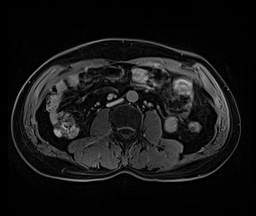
Hepatobiliary-phase MRI of the liver with Gd-EOB-DTPA, axial slice.
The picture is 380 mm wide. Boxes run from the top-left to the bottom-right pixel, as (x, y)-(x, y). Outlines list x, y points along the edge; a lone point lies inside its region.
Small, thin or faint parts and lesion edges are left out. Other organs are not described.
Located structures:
- Right paraspinal musculature: outline (101, 140) (107, 142) (109, 150) (112, 147) (111, 142) (120, 149) (120, 154) (116, 158) (118, 161) (116, 166) (112, 168) (105, 167) (99, 161) (97, 166) (93, 166) (76, 160) (75, 155) (77, 153) (92, 148)
- Left paraspinal musculature: outline (144, 142) (172, 157) (173, 164) (169, 167) (153, 166) (150, 169) (145, 164) (134, 166) (129, 152) (138, 144) (140, 153) (147, 147) (143, 146)